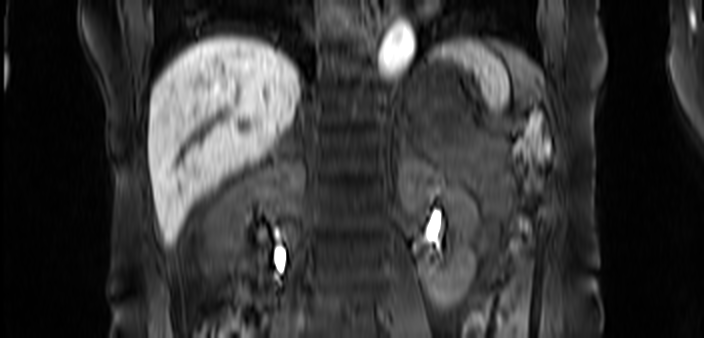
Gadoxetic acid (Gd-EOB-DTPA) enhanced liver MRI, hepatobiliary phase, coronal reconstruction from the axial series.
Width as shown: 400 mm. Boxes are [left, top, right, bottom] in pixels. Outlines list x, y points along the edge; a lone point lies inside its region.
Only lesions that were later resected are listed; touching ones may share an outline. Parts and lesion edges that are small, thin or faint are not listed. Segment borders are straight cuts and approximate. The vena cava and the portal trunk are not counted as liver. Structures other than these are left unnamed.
{"liver": "box [148, 37, 297, 237] and outline 459,37 472,37 501,59 507,75 509,98 498,110 486,104 486,96 480,93 480,80 474,73 469,73 462,62 455,62 452,57 434,56 437,42 456,42"}